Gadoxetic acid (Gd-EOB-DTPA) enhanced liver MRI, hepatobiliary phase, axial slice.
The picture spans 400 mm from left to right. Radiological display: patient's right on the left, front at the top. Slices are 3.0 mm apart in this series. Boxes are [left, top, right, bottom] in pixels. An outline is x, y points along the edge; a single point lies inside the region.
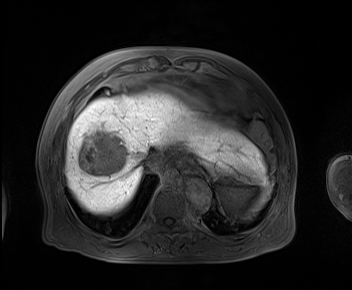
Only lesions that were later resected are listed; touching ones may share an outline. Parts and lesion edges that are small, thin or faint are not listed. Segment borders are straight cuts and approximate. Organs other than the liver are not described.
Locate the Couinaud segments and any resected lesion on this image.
Couinaud segment II is seen at outline 153,93 168,94 182,103 197,118 234,131 251,141 263,159 265,182 253,184 235,176 220,174 211,170 201,161 196,152 182,140 156,145 154,142. Couinaud segment IV is seen at outline 145,92 152,92 153,103 153,143 149,146 147,152 145,152 140,146 90,105 93,101 99,98 129,97. Couinaud segment VII occupies outline 138,164 141,166 141,172 135,191 122,207 113,212 97,213 86,209 77,200 67,185. Couinaud segment VIII occupies outline 89,105 140,147 146,154 137,164 67,184 66,154 68,137 76,118. The lesion is seen at outline 99,130 114,131 119,137 124,140 127,147 124,166 119,171 106,176 90,175 81,171 78,167 78,154 83,144 84,138, lying in Couinaud segment VIII, longest diameter 62 mm here, hypointense to the surrounding liver.